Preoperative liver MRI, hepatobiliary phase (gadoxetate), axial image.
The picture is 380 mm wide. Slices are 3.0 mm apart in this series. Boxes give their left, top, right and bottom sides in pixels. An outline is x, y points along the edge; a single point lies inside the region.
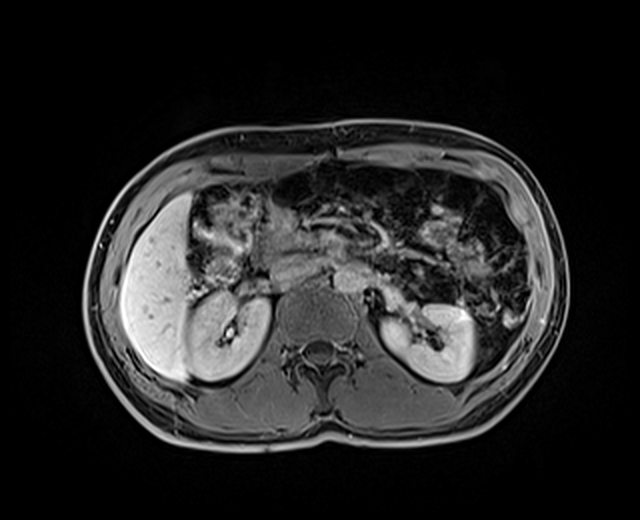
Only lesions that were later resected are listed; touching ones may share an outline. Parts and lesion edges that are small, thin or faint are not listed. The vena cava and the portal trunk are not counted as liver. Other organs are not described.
Liver: outline (186, 190) (193, 198) (185, 218) (183, 256) (185, 313) (181, 322) (181, 363) (187, 375) (183, 381) (172, 381) (158, 373) (128, 339) (122, 325) (120, 290) (138, 238) (150, 227) (160, 210). The right back muscle group (paraspinal) occupies outline (274, 372) (287, 376) (290, 384) (299, 382) (300, 378) (307, 378) (313, 384) (317, 401) (305, 425) (297, 429) (240, 429) (208, 421) (194, 409) (194, 404) (202, 396) (237, 394). Left back muscle group (paraspinal): outline (358, 370) (377, 372) (412, 390) (453, 396) (455, 407) (437, 419) (417, 425) (380, 427) (350, 423) (332, 403) (330, 382) (338, 376) (351, 378).
No resected lesion lies on this slice.